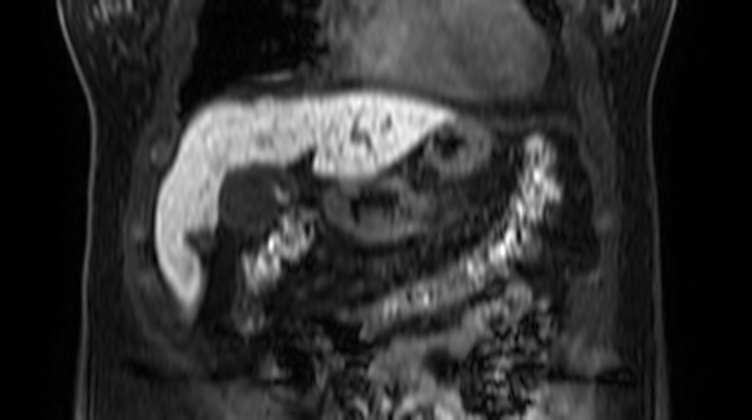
Preoperative liver MRI, hepatobiliary phase (gadoxetate), coronal reformatted image.
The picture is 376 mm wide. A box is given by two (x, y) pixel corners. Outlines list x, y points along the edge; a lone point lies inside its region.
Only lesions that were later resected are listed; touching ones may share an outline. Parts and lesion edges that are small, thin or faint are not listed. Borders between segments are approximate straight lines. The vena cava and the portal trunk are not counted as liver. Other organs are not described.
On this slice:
- Liver: outline (349, 92) (402, 92) (405, 96) (418, 96) (448, 108) (451, 118) (425, 131) (392, 163) (360, 179) (339, 179) (315, 171) (314, 147) (292, 163) (229, 167) (221, 177) (217, 197) (215, 230) (223, 234) (215, 241) (211, 254) (197, 261) (199, 286) (187, 303) (160, 262) (156, 213) (162, 185) (178, 158) (190, 125) (217, 104) (346, 96)
- Lesion: (184, 224)-(223, 255); lying in segment V; measuring 20 mm on this slice; hypointense to the surrounding liver